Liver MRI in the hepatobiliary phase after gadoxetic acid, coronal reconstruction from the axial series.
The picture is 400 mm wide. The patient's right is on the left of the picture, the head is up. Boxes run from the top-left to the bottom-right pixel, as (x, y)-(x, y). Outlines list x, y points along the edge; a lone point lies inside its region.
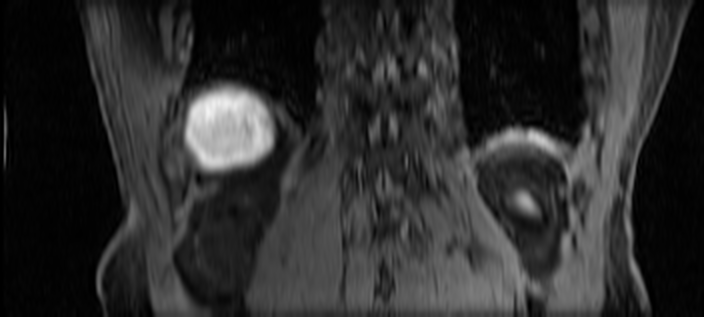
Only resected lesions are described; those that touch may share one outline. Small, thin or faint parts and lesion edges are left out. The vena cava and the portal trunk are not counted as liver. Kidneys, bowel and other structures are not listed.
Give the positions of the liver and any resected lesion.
The liver lies at outline (215, 90) (242, 90) (245, 95) (254, 95) (265, 107) (271, 146) (254, 163) (237, 163) (234, 168) (205, 168) (188, 146) (186, 128) (192, 107) (203, 95) (212, 95).
No resected lesion lies on this slice.